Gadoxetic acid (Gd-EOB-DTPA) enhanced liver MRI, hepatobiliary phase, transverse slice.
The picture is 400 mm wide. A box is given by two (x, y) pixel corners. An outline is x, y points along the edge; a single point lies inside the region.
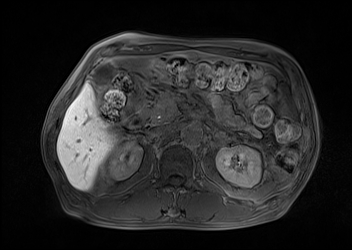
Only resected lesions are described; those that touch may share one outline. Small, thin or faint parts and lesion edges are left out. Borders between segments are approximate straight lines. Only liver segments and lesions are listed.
Segment V (right anterior section, inferior) is seen at (81, 124). Segment VI (right posterior section, inferior) lies at (80, 161).
This slice passes through no resected lesion.